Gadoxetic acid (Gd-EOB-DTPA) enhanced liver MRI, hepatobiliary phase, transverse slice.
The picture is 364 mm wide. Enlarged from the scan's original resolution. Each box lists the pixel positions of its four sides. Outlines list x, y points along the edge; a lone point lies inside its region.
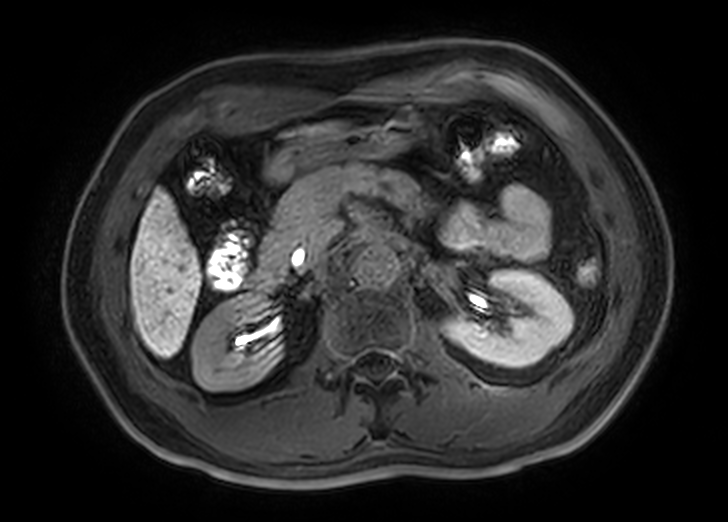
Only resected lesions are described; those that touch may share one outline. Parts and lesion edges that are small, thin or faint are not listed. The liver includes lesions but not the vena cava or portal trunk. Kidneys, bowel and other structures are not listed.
Liver: outline (156, 190) (169, 196) (195, 252) (199, 276) (185, 337) (171, 355) (156, 353) (144, 341) (132, 301) (132, 252) (140, 222). The right paraspinal muscle group is seen at outline (306, 392) (331, 394) (335, 398) (331, 410) (334, 420) (346, 417) (348, 402) (352, 400) (369, 406) (371, 417) (367, 423) (355, 424) (363, 433) (341, 455) (262, 459) (222, 447) (206, 435) (206, 422) (218, 414) (263, 408). The left paraspinal muscle group lies at outline (440, 382) (508, 400) (529, 400) (545, 392) (545, 401) (535, 423) (521, 435) (483, 445) (452, 445) (459, 435) (439, 445) (426, 443) (390, 425) (386, 412) (394, 394) (419, 402) (428, 386).